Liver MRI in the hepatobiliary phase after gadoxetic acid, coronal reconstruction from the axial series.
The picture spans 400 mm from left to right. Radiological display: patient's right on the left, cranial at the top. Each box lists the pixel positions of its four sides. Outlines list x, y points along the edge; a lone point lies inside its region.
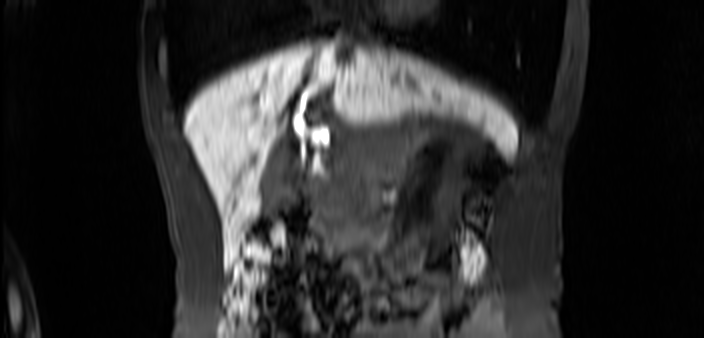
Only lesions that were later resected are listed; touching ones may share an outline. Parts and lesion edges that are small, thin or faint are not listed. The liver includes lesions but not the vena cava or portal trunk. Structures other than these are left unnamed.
Liver: outline (293, 42) (380, 42) (389, 53) (436, 63) (497, 96) (515, 122) (517, 151) (504, 157) (482, 126) (430, 110) (409, 110) (382, 126) (351, 126) (334, 109) (334, 85) (319, 83) (318, 94) (301, 94) (297, 109) (281, 117) (285, 130) (271, 143) (261, 175) (259, 215) (225, 268) (222, 217) (184, 135) (186, 107) (223, 69).
No resected lesion lies on this slice.